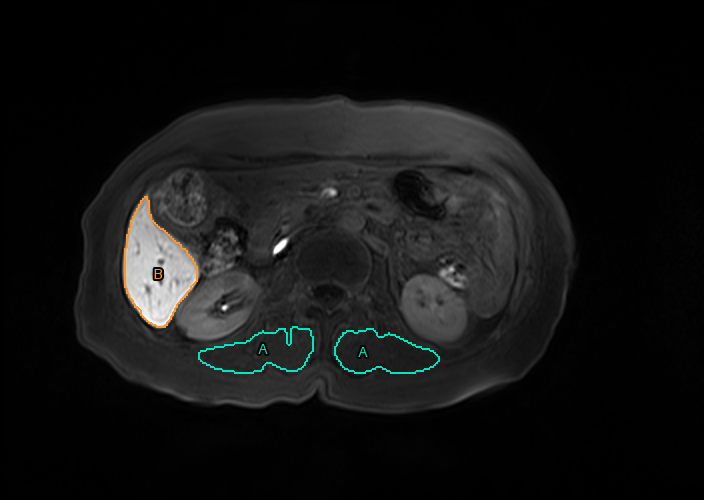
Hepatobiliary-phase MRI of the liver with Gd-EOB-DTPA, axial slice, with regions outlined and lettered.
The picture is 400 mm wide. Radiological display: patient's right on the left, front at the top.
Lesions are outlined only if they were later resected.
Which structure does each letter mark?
A: paraspinal musculature
B: liver